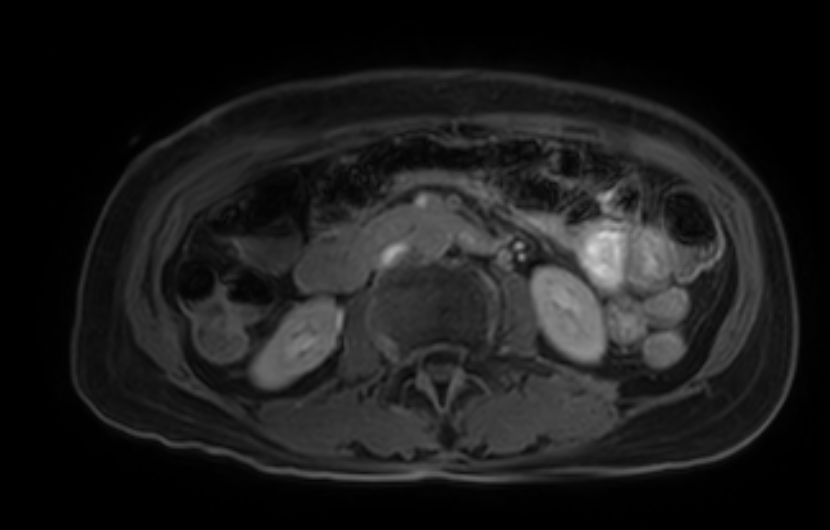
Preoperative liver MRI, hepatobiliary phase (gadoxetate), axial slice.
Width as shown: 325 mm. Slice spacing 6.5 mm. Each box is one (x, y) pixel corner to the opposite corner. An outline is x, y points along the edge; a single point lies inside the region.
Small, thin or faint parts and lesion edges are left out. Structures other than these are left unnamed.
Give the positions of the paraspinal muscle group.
The right paraspinal muscle group occupies (258, 390) to (430, 460). The left paraspinal muscle group occupies (457, 385) to (617, 453).